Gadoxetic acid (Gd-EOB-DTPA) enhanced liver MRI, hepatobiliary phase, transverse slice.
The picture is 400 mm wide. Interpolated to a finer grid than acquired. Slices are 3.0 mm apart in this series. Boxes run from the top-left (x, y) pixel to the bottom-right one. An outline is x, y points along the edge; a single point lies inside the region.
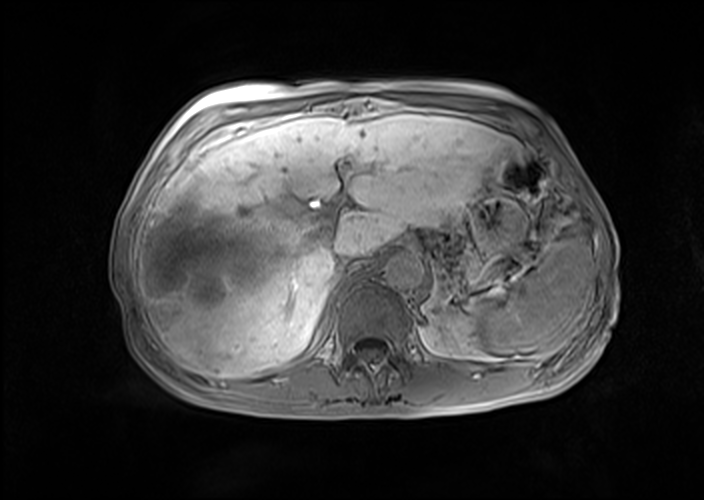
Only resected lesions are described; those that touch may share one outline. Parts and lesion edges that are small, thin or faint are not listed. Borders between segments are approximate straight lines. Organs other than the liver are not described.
S1 lies at (361, 232). S3 lies at (424, 168). S4 is seen at (304, 150). S7 lies at (232, 330). S8 lies at (209, 229). Liver lesion: (144, 174) to (279, 359), lying in S8, partly also S7, 106 mm across on this slice, hypointense to the surrounding liver.